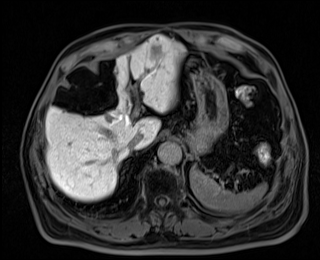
Preoperative liver MRI, hepatobiliary phase (gadoxetate), axial slice.
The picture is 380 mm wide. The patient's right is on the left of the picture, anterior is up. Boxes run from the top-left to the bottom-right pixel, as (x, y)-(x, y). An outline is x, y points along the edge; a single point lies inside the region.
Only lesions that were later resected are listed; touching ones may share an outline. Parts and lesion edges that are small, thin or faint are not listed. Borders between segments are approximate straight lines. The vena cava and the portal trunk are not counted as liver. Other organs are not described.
Liver: outline (156, 34) (186, 49) (178, 105) (161, 114) (143, 104) (130, 70) (124, 89) (127, 118) (134, 126) (143, 118) (155, 117) (161, 121) (159, 129) (142, 148) (134, 148) (142, 139) (139, 132) (130, 140) (111, 193) (95, 200) (68, 194) (47, 164) (48, 109) (54, 106) (83, 117) (116, 110) (114, 59) (123, 53) (130, 58) (141, 42). The spleen is seen at outline (193, 166) (195, 166) (196, 170) (201, 174) (214, 181) (222, 192) (228, 191) (233, 195) (238, 195) (254, 189) (261, 183) (266, 184) (266, 189) (252, 206) (243, 210) (230, 212) (213, 210) (200, 202) (192, 189) (190, 172). The focal liver lesion occupies (150, 44)-(162, 61), lying in Couinaud segment III, measuring 22 mm on this slice, darker than the surrounding parenchyma.